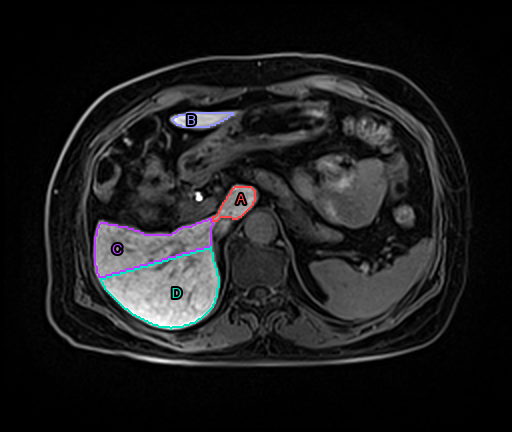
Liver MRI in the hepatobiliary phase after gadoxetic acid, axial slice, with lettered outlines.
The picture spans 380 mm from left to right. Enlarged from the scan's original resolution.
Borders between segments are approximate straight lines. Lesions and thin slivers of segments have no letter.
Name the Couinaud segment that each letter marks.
A: Couinaud segment I
B: Couinaud segment III
C: Couinaud segment V
D: Couinaud segment VI